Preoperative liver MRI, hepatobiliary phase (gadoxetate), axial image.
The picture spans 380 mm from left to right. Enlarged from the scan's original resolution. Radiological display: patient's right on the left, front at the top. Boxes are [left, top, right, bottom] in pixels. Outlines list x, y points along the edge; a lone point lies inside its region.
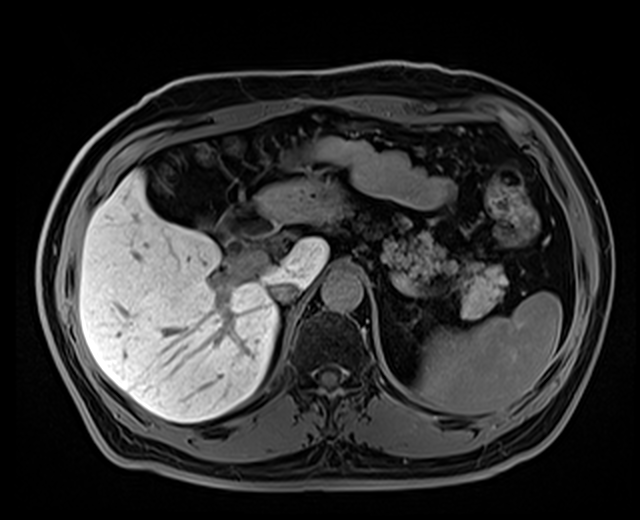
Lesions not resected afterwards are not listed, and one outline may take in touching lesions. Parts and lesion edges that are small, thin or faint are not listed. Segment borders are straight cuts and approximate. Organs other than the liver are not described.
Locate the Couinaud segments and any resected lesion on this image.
Segment 1 lies at outline 304,238 321,238 329,250 327,259 315,279 303,289 293,283 266,285 262,278 272,268 279,266 292,248. Segment 4 is seen at outline 134,172 137,172 141,176 141,185 143,186 143,195 145,196 145,201 139,197 136,197 133,193 118,187 124,178 127,178. Segment 5 lies at outline 116,188 147,202 160,220 199,232 215,244 219,250 219,263 207,276 207,283 216,294 231,294 242,284 263,282 271,301 90,349 80,319 84,238 94,212. Segment 6 occupies outline 266,302 275,306 277,325 263,377 245,399 209,419 172,421 146,409 100,367 92,353 94,348.
No lesion that was later resected is cut by this slice.